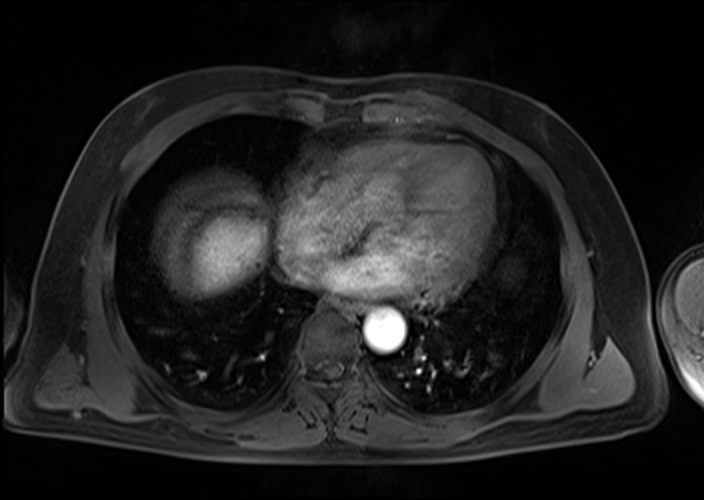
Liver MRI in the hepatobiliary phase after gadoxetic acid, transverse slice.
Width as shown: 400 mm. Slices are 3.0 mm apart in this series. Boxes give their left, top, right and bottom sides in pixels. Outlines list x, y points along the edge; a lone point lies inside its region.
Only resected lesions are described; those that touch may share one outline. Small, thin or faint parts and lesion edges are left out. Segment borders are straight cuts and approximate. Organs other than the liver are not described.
{"segment VIII": "(227, 254)"}
No lesion that was later resected is cut by this slice.